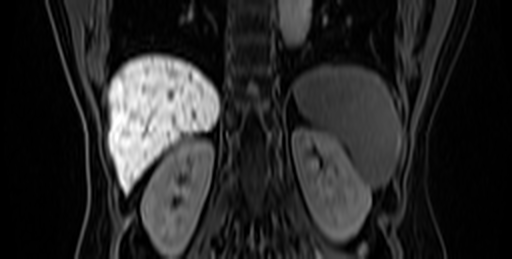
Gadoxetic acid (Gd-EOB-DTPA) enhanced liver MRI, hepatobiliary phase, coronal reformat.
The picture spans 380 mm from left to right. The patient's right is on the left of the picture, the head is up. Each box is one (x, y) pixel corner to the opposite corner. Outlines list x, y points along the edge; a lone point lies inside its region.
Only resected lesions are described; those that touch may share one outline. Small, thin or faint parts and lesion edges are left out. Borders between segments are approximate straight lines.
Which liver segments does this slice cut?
Segments VI and VII.
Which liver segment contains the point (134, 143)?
Segment VI (right posterior section, inferior).
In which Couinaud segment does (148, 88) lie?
Segment VII (right posterior section, superior).